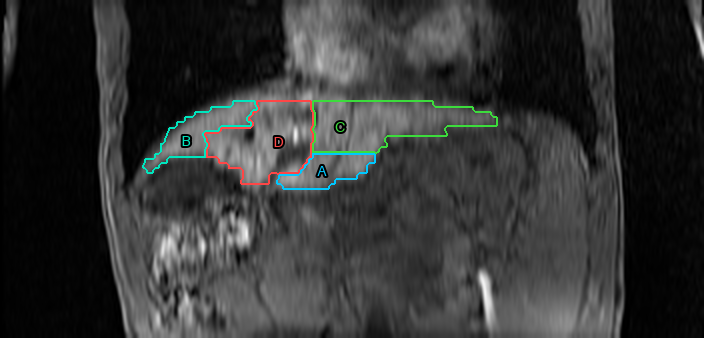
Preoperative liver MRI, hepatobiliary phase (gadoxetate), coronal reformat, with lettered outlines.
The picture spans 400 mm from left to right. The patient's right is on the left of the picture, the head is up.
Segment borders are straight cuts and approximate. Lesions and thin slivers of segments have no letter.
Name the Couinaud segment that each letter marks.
A: Couinaud segment III
B: Couinaud segment VIII
C: Couinaud segment II
D: Couinaud segment IV